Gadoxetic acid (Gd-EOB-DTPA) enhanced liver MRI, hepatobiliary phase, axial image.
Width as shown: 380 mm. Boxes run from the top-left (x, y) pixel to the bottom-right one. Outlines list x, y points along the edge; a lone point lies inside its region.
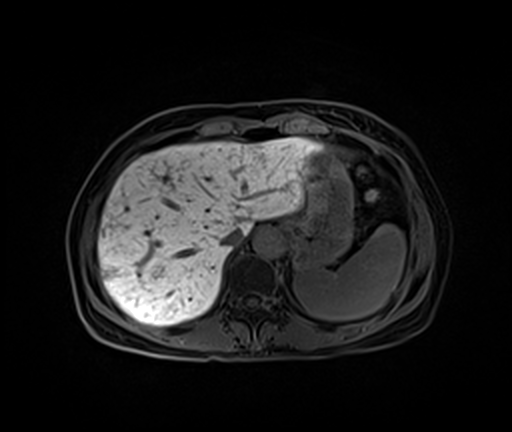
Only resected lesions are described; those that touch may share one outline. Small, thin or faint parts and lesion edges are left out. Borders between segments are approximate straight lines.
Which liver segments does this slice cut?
Segments 1, 2, 4, 7 and 8.
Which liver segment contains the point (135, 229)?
Segment 8.
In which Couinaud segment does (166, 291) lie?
Segment 7.
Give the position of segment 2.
Outline 278,138 305,138 319,146 319,149 307,158 307,173 301,182 299,207 283,215 255,221 243,217 228,221 196,144 255,144.
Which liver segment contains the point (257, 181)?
Segment 2.
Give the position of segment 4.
Outline 180,144 195,144 229,222 227,225 214,223 189,211 116,185 120,174 140,156.